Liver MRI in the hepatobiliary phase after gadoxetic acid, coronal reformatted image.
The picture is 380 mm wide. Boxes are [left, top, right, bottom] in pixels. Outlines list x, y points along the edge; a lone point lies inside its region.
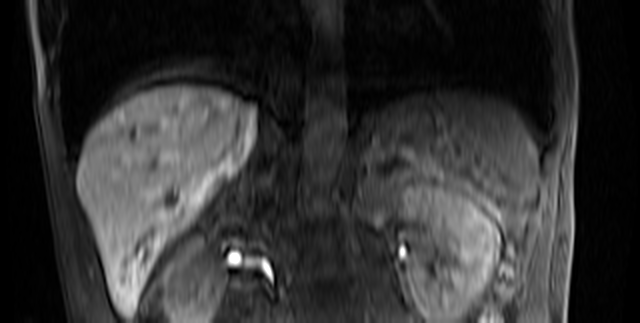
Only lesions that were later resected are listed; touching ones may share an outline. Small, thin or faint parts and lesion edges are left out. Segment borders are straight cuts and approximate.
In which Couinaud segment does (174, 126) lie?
Couinaud segment VII.
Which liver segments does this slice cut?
Couinaud segments VI and VII.
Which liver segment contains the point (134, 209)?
Couinaud segment VI.